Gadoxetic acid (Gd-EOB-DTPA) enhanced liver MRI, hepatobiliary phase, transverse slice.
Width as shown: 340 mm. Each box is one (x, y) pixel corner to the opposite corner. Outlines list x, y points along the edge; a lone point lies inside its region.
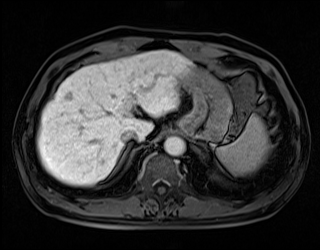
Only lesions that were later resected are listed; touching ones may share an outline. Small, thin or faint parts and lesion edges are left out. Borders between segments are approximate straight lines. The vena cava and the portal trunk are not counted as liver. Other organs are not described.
{"liver": "outline 157,50 175,52 190,63 188,72 177,82 177,105 158,116 153,116 136,103 130,110 131,116 149,121 153,127 141,140 134,131 125,130 120,136 122,146 114,165 103,178 96,182 71,184 53,175 42,162 38,137 43,110 54,98 60,85 83,67", "spleen": "outline 253,116 256,117 263,129 263,133 265,134 266,150 255,167 247,169 246,171 235,171 222,161 217,151 223,146 237,142 243,136 247,124", "focal liver lesion": "outline 70,90 72,93 73,98 70,101 69,100 64,100 64,96 65,95 65,94 66,94 68,92 68,91 69,91; located in Couinaud segment VIII; longest diameter 13 mm here; darker than the surrounding parenchyma"}